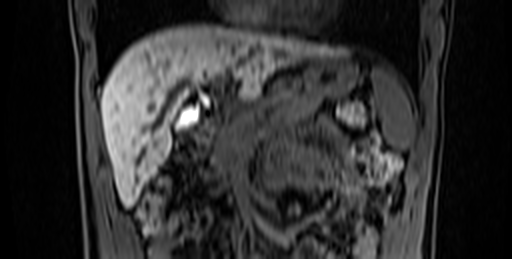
Hepatobiliary-phase MRI of the liver with Gd-EOB-DTPA, coronal reformatted image.
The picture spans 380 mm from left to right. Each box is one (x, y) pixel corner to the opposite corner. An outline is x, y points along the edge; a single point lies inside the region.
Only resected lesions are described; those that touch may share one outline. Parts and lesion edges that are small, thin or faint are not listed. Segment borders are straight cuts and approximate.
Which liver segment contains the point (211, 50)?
Segment IV.
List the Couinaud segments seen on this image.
Segments I, II, IV, V and VIII.
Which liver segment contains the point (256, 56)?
Segment II.
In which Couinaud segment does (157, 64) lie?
Segment VIII.
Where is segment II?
Outline 241,32 258,32 260,36 280,36 282,40 308,40 311,45 345,49 345,55 304,56 302,60 294,60 292,64 282,64 280,68 274,68 268,76 235,76 236,49 240,43.